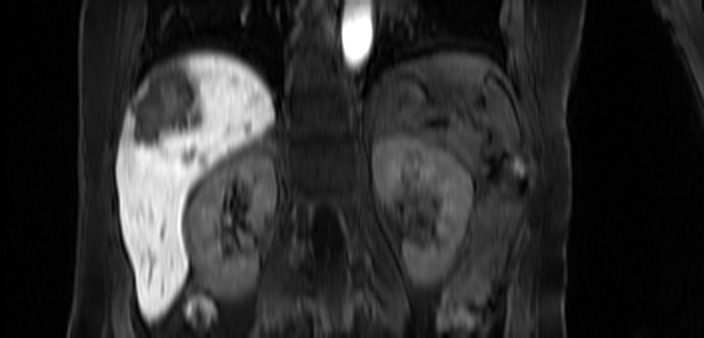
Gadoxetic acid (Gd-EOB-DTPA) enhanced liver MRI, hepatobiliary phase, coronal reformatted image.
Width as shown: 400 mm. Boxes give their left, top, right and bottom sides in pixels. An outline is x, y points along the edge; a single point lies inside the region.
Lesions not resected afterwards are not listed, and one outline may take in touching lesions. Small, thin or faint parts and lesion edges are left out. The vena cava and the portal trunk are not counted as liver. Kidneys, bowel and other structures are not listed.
Liver: outline (187, 53) (232, 53) (246, 63) (271, 96) (275, 120) (262, 136) (242, 142) (222, 163) (213, 163) (191, 180) (181, 212) (187, 249) (185, 283) (169, 310) (158, 321) (147, 321) (140, 310) (136, 276) (124, 241) (116, 194) (116, 154) (124, 112) (146, 75) (167, 58) (184, 58). Spleen: outline (489, 79) (494, 79) (495, 83) (503, 91) (507, 101) (507, 109) (511, 112) (507, 120) (511, 122) (515, 133) (514, 136) (507, 136) (508, 128) (500, 125) (496, 107) (492, 104) (490, 98). The focal liver lesion lies at outline (167, 58) (182, 58) (199, 80) (195, 96) (199, 125) (186, 131) (169, 126) (171, 135) (163, 136) (159, 146) (154, 142) (152, 147) (141, 147) (132, 141) (136, 125) (132, 107) (146, 93) (148, 75), measuring 56 mm on this slice, hypointense relative to the liver.